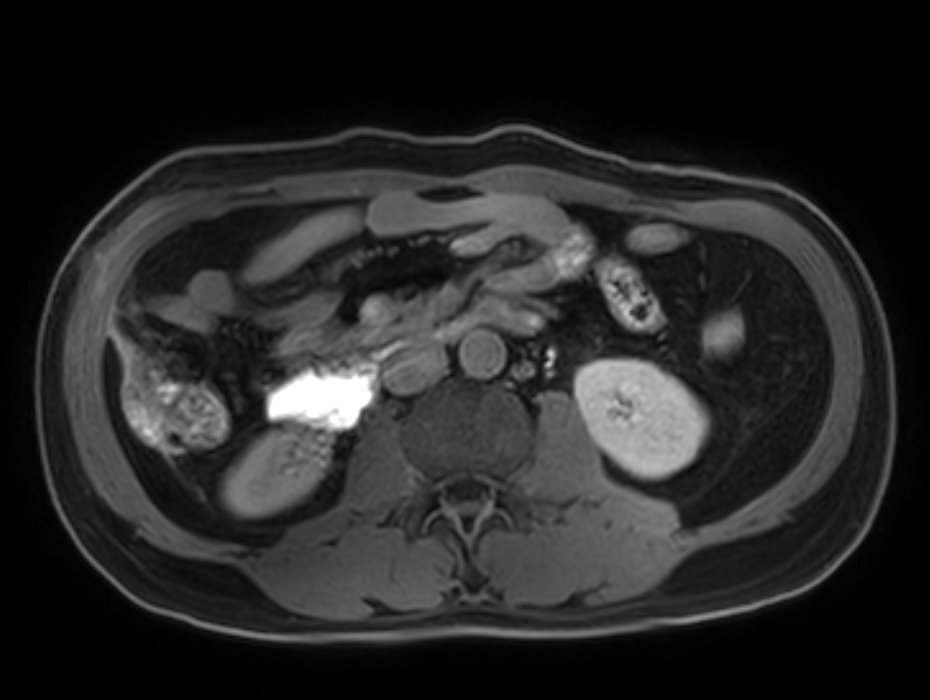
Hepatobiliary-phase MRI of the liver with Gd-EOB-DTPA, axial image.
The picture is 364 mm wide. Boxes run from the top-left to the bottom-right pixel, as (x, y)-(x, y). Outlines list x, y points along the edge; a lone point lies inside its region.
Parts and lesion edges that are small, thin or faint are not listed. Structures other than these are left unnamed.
The right paraspinal musculature is seen at (258, 512)-(456, 618). The left paraspinal musculature is seen at (480, 501)-(680, 605).